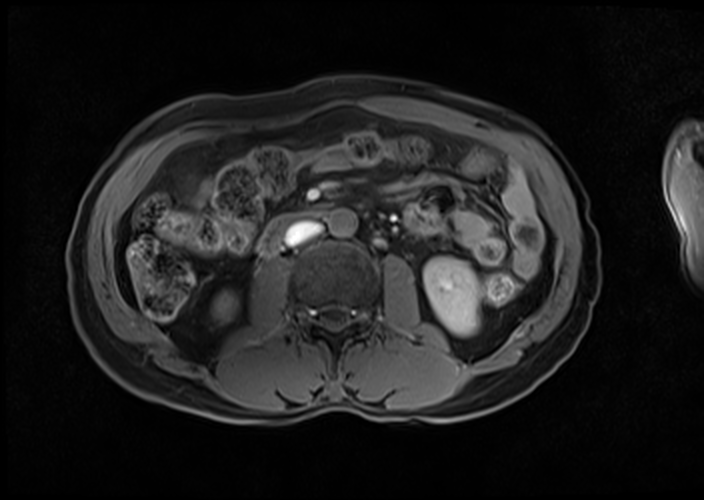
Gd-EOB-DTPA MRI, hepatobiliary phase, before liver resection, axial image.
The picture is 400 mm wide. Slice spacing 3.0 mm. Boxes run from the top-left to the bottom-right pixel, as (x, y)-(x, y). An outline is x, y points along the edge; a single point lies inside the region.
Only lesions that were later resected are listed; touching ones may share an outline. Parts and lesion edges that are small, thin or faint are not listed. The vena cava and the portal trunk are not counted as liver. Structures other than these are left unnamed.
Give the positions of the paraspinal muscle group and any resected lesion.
Right paraspinal muscle group: outline (270, 344) (313, 348) (323, 366) (319, 385) (303, 399) (284, 399) (276, 395) (275, 389) (270, 389) (275, 405) (248, 405) (218, 387) (216, 370) (222, 364) (241, 356) (242, 352) (259, 350). The left paraspinal muscle group occupies outline (386, 342) (399, 342) (445, 360) (453, 370) (451, 387) (441, 397) (421, 405) (386, 405) (384, 402) (395, 391) (390, 391) (379, 401) (360, 401) (357, 391) (344, 387) (342, 358) (356, 346) (383, 346).
This slice passes through no resected lesion.